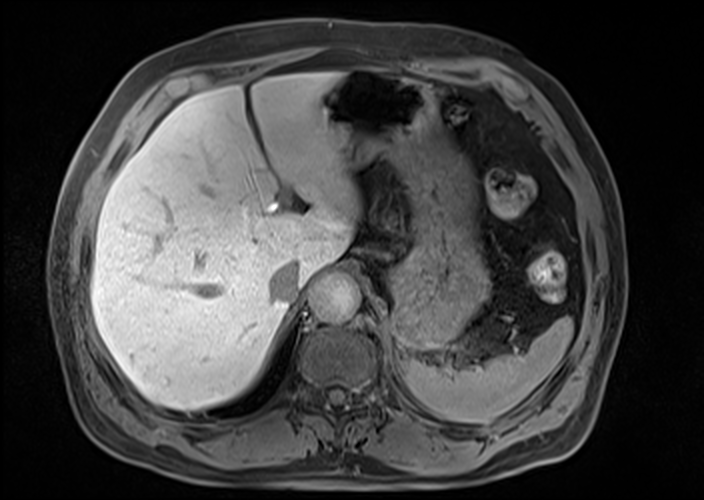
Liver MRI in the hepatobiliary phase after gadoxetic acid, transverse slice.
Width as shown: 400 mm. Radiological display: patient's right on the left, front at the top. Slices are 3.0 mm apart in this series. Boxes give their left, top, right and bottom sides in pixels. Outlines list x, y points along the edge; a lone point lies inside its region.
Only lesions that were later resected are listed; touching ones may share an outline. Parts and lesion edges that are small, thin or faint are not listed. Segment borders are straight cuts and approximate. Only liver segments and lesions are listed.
Segment I (caudate lobe): outline (312, 210) (324, 218) (353, 222) (353, 239) (337, 259) (314, 271) (298, 289) (298, 262) (280, 265) (270, 238) (276, 222) (284, 214) (305, 214). Segment III (left lateral section, inferior) is seen at outline (306, 72) (347, 72) (340, 75) (317, 102) (325, 133) (355, 194) (355, 209) (345, 221) (316, 213) (312, 204) (278, 175) (254, 113) (254, 84) (274, 76). Segment IV (left medial section) occupies outline (228, 86) (239, 86) (243, 90) (245, 117) (253, 137) (281, 178) (277, 180) (273, 194) (273, 211) (281, 217) (275, 222) (271, 235) (154, 135) (164, 118) (188, 98). Segment VII (right posterior section, superior): outline (268, 282) (271, 299) (285, 304) (285, 311) (257, 373) (237, 395) (193, 409) (170, 407) (146, 397) (108, 349) (94, 315) (94, 306) (98, 304). Segment VIII (right anterior section, superior) occupies outline (152, 134) (271, 236) (269, 245) (279, 267) (267, 283) (92, 303) (96, 234) (106, 196) (120, 172).